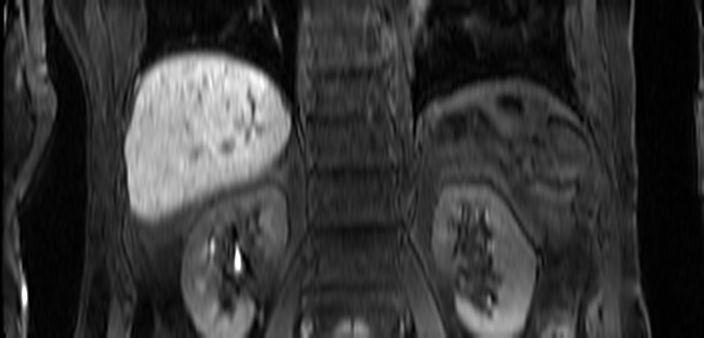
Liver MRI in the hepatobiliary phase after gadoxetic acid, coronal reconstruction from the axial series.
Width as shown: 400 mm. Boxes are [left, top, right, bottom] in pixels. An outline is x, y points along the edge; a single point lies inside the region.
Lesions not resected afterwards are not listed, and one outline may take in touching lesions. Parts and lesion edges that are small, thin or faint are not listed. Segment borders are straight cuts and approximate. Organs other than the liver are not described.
Segment VI (right posterior section, inferior): outline 129,132 287,132 287,135 275,157 252,179 238,179 228,189 215,189 213,194 205,194 202,200 187,200 184,205 169,210 166,216 149,221 147,216 139,216 130,204 126,162. Segment VII (right posterior section, superior) lies at outline 173,53 222,53 237,63 248,63 251,69 264,74 277,91 289,117 289,130 130,131 134,107 146,75 155,63 170,58.
No resected lesion lies on this slice.